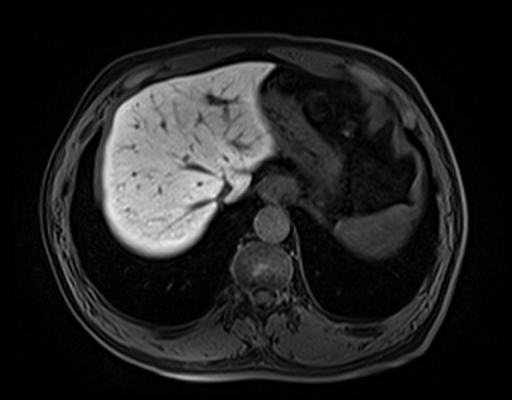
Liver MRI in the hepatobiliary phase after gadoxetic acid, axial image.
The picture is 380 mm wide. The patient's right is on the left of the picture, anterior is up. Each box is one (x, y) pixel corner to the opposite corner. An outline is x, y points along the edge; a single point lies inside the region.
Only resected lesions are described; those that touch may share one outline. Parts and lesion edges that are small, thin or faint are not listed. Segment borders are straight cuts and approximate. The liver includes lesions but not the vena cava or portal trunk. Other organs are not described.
{"liver": "outline 240,62 275,64 261,78 255,92 257,109 273,140 271,153 247,172 251,176 247,189 227,203 224,198 230,193 230,184 223,180 213,198 213,213 203,231 189,245 165,255 150,255 134,249 116,235 104,209 104,150 118,108 152,84 195,76", "spleen": "outline 392,206 405,206 407,213 411,214 407,233 395,249 387,253 370,255 354,249 348,240 340,235 340,222 371,218"}